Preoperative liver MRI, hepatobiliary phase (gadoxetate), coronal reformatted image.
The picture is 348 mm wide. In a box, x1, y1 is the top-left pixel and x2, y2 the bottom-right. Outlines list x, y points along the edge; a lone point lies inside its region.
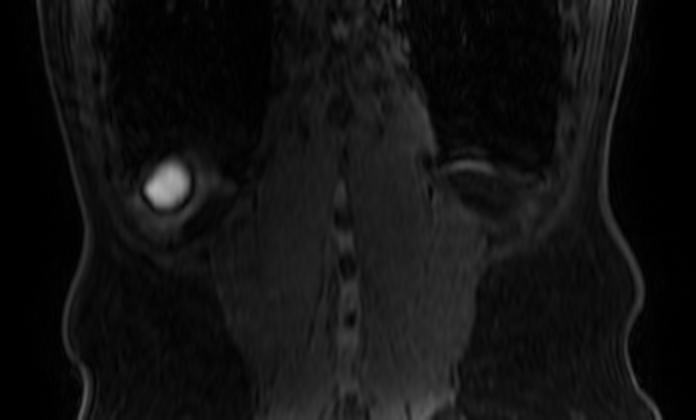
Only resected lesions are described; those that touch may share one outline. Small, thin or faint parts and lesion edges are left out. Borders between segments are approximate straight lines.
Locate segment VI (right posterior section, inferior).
Outline 153,176 192,176 195,182 185,183 183,186 195,190 189,191 179,201 180,207 163,207 160,203 151,203 146,198 150,194 148,181.
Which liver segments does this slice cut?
Segment VI.